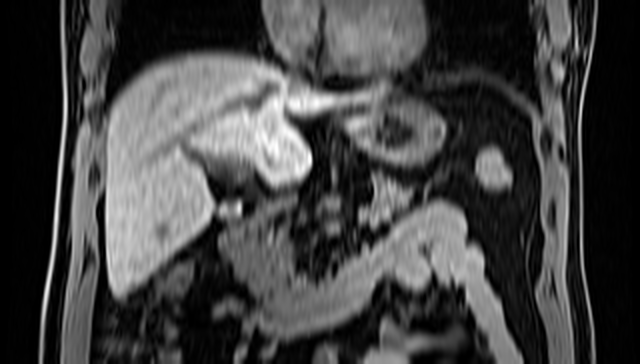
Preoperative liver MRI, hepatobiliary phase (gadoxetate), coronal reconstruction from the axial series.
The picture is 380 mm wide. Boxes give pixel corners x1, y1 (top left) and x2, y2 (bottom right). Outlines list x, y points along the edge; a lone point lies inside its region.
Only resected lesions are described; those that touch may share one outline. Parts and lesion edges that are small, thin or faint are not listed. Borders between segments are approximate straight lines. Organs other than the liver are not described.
Couinaud segment I lies at outline 283,111 309,147 311,165 300,181 271,186 250,157 262,132. Couinaud segment II: outline 290,86 308,86 311,91 326,91 329,96 346,96 347,99 337,100 334,105 325,105 322,110 315,110 312,115 289,116 286,114 286,107 and point (374, 93). Couinaud segment IV lies at outline 258,66 270,66 273,71 278,71 285,84 289,86 289,94 285,110 269,122 254,146 254,122 258,109 256,102 262,89. Couinaud segment V lies at outline 193,161 199,163 213,198 209,221 188,242 177,247 154,272 149,272 142,282 135,282 128,292 117,297 110,286 106,261 108,162. Couinaud segment VIII lies at outline 186,51 233,51 235,56 247,56 249,61 257,62 261,89 255,102 251,155 195,156 192,161 108,161 108,127 112,107 120,92 155,61 184,56.
No lesion that was later resected is cut by this slice.